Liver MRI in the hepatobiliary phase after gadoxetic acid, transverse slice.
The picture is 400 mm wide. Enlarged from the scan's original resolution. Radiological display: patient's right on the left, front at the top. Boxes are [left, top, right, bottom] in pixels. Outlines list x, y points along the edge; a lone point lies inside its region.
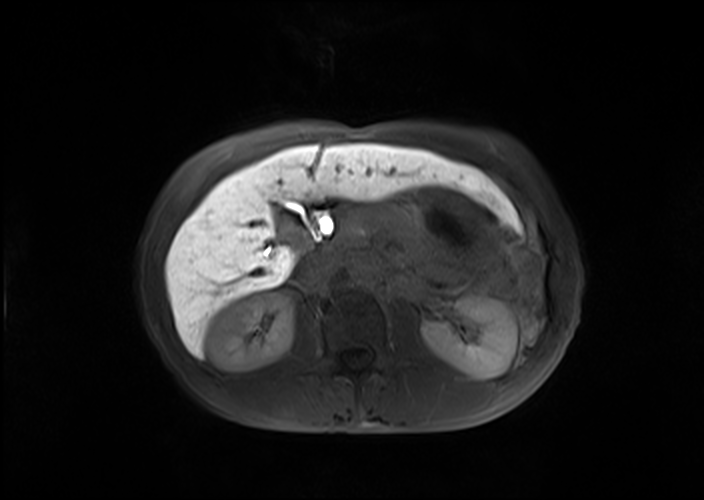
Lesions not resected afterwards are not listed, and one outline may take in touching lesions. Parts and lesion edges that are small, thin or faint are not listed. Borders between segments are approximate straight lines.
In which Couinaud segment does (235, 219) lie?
Couinaud segment V.
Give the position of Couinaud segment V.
Outline 254,164 259,164 281,196 269,202 269,211 275,241 291,250 293,263 172,247 178,228 194,208 228,176.
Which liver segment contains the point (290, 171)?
Couinaud segment IV.
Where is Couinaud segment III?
Outline 332,144 401,146 479,168 509,198 519,214 521,231 508,225 479,199 445,185 412,185 381,199 344,199 330,195 316,179 316,166 320,154.
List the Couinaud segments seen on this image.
Couinaud segments III, IV, V and VI.